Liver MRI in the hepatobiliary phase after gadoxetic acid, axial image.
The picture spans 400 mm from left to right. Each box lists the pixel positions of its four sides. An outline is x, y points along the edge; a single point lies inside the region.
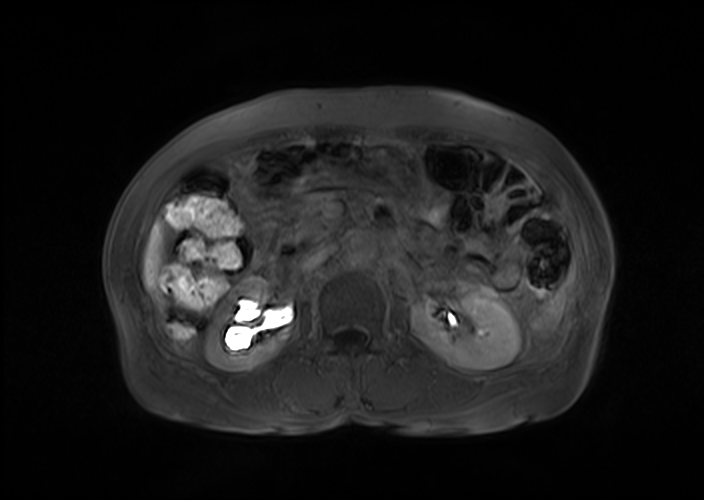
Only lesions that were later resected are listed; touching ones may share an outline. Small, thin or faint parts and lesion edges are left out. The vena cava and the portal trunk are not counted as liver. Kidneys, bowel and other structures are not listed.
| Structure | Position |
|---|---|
| liver | (152, 253) |
| right paraspinal musculature | (304, 383) |
| left paraspinal musculature | (412, 385) |
No resected lesion lies on this slice.